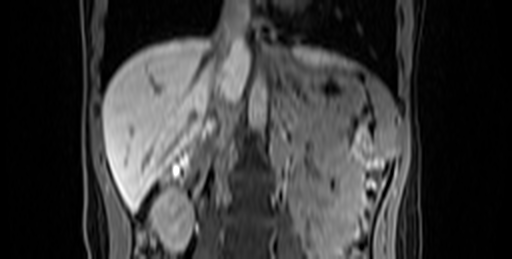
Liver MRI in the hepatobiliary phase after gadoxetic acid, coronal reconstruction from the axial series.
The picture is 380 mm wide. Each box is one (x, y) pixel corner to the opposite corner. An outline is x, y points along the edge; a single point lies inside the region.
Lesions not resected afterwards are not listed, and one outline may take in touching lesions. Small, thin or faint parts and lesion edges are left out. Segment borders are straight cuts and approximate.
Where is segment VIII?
Outline 163,40 207,41 217,78 207,104 104,104 108,86 118,69 142,49 148,49 150,45 160,45.
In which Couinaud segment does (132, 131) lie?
Segment V.
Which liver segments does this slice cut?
Segments I, II, V, VI and VIII.
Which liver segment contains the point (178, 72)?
Segment VIII.
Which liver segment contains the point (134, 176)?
Segment VI.
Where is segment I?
Outline 237,36 243,37 249,49 249,71 239,99 225,100 220,91 222,65 232,41.